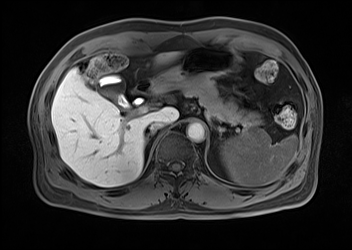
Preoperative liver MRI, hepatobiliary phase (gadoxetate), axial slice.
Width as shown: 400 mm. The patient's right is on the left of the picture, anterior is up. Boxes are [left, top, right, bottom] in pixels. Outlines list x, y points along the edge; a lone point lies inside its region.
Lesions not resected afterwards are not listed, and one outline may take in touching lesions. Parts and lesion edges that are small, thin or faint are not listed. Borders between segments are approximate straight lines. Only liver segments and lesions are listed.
Segment I (caudate lobe) lies at [145, 107, 179, 124]. Segment V (right anterior section, inferior) is seen at outline 74,67 77,67 78,72 90,89 101,95 118,108 121,117 136,119 144,116 147,125 143,130 143,133 57,141 57,135 51,119 51,108 60,84 66,74. Segment VI (right posterior section, inferior) is seen at [58, 134, 144, 187].
This slice passes through no resected lesion.